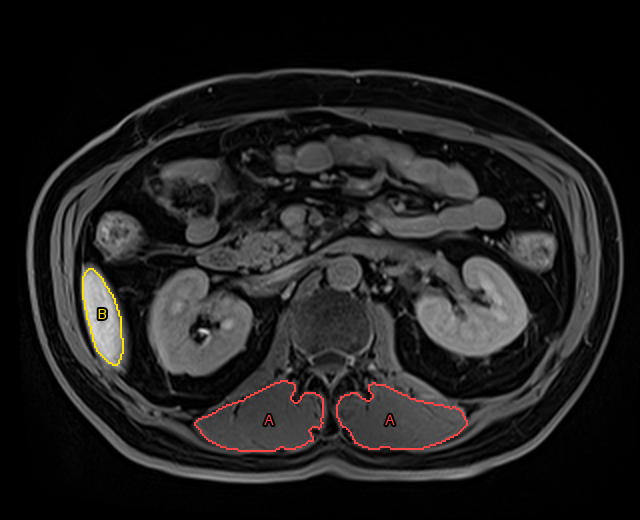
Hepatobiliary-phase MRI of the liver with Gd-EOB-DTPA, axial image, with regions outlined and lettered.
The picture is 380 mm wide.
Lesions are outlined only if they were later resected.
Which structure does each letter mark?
A: paraspinal musculature
B: liver